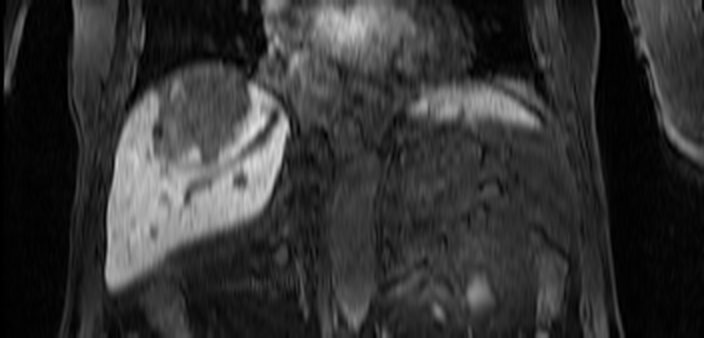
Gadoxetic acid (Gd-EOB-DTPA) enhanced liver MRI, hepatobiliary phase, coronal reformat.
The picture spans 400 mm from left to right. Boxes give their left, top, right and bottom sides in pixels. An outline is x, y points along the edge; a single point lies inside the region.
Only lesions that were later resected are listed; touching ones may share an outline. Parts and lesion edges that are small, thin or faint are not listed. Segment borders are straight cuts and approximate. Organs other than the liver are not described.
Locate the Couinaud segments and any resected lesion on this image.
Segment II is seen at outline (442, 85) (493, 85) (495, 90) (502, 90) (525, 111) (531, 112) (537, 130) (527, 131) (524, 126) (515, 126) (512, 120) (416, 120) (412, 114) (414, 101) (424, 100). Segment V occupies outline (114, 180) (275, 180) (275, 183) (256, 221) (247, 221) (236, 231) (215, 231) (212, 237) (189, 242) (186, 247) (171, 252) (166, 263) (153, 263) (150, 268) (143, 269) (131, 268) (128, 263) (106, 263) (106, 217). Segment VI occupies outline (106, 264) (128, 264) (131, 269) (142, 269) (143, 273) (131, 279) (125, 289) (108, 289). Segment VII occupies outline (258, 90) (264, 90) (275, 101) (287, 122) (287, 141) (278, 168) (267, 168) (266, 159) (260, 157) (258, 143) (262, 141) (264, 117) (258, 104). Segment VIII: outline (189, 63) (214, 63) (217, 69) (244, 74) (257, 85) (257, 104) (263, 117) (259, 157) (265, 159) (267, 169) (277, 169) (275, 179) (114, 179) (118, 143) (134, 107) (154, 85) (164, 85) (171, 74) (178, 74). The hepatic lesion is seen at outline (189, 63) (214, 63) (217, 69) (226, 69) (229, 74) (244, 74) (243, 83) (249, 85) (251, 91) (249, 114) (233, 128) (231, 141) (206, 168) (175, 168) (166, 162) (160, 143) (156, 141) (156, 91) (172, 85) (176, 75), located in segment VIII, longest diameter 67 mm here, hypointense relative to the liver.